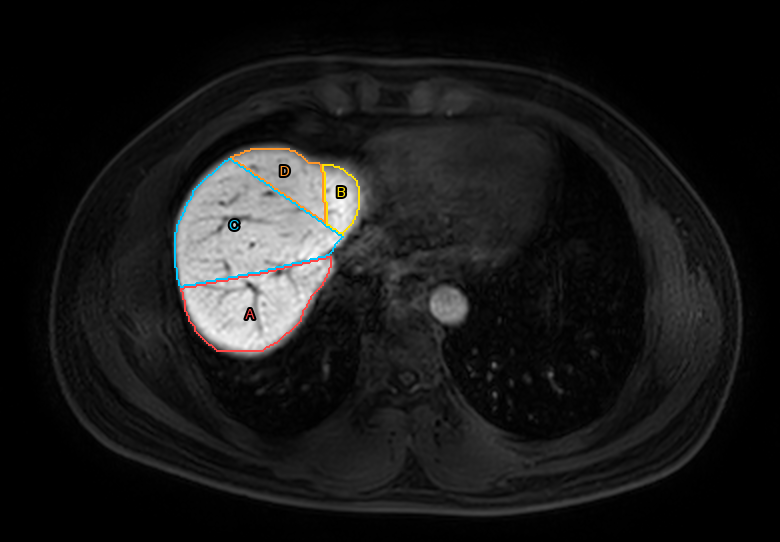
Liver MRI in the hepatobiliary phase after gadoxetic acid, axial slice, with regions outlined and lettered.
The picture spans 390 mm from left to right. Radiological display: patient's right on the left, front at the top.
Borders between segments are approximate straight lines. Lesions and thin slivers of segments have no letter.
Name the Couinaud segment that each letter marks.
A: S7
B: S2
C: S8
D: S4